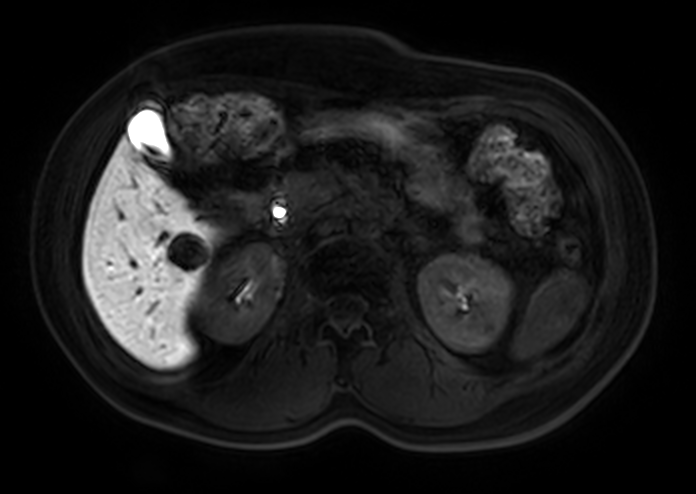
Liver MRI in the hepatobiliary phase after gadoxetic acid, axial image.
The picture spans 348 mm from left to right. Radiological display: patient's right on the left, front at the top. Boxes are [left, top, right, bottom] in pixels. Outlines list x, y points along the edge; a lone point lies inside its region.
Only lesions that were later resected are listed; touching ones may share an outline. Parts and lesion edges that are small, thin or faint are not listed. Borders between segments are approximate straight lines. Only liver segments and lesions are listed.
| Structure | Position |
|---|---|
| S5 | outline 124,130 131,155 168,188 181,192 191,204 193,215 205,224 211,238 211,257 88,291 84,275 88,216 100,178 |
| S6 | outline 204,258 211,259 199,278 197,297 183,310 187,312 187,339 195,348 193,355 173,367 140,361 104,325 90,292 |
This slice passes through no resected lesion.